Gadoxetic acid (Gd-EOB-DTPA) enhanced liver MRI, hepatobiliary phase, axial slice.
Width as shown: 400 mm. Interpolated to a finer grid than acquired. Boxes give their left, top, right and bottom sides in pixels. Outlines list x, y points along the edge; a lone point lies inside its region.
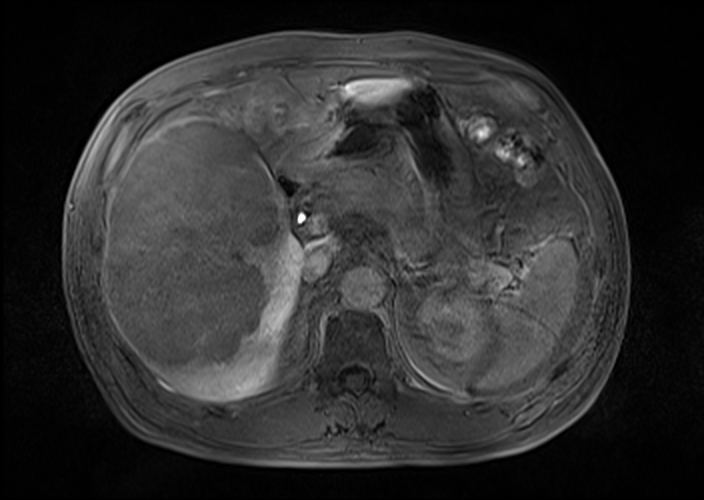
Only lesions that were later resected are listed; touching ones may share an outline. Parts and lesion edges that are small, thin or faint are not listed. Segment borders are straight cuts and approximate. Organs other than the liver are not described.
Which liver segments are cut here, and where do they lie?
S3 lies at outline (400, 76) (407, 78) (411, 85) (399, 97) (379, 101) (348, 101) (340, 93) (340, 88) (350, 80). S5: outline (194, 116) (223, 118) (243, 128) (255, 140) (289, 202) (289, 233) (301, 248) (303, 269) (299, 281) (291, 287) (150, 369) (124, 341) (108, 311) (104, 271) (106, 214) (132, 156) (164, 126). S6 is seen at outline (294, 284) (297, 284) (295, 299) (283, 341) (277, 350) (275, 373) (259, 393) (243, 399) (206, 399) (174, 387) (152, 371). The hepatic lesion lies at outline (182, 120) (209, 120) (237, 130) (263, 156) (289, 202) (279, 247) (269, 258) (265, 311) (237, 355) (223, 363) (182, 365) (150, 357) (110, 307) (116, 188) (142, 146), in S5, 140 mm across on this slice, darker than the surrounding parenchyma.